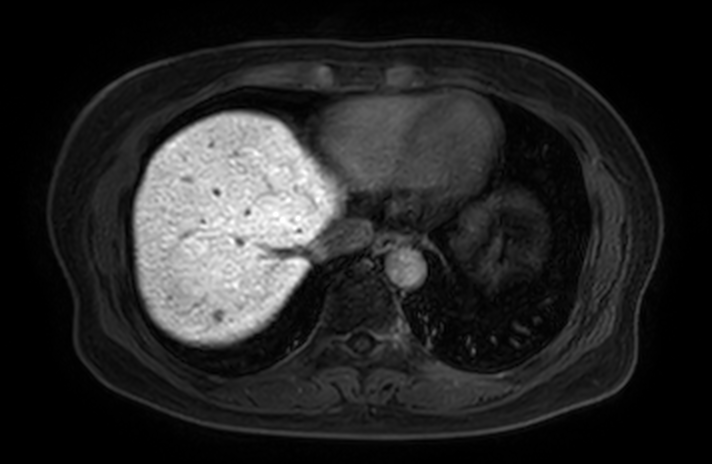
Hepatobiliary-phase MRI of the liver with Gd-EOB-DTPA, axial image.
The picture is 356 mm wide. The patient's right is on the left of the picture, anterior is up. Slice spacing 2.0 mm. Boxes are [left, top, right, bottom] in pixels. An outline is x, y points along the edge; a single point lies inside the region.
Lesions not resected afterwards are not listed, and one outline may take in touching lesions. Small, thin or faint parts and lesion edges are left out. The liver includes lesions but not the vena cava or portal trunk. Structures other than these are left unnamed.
The liver lies at [134, 112, 333, 343].
No lesion that was later resected is cut by this slice.